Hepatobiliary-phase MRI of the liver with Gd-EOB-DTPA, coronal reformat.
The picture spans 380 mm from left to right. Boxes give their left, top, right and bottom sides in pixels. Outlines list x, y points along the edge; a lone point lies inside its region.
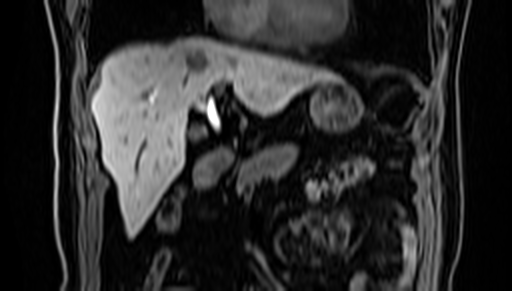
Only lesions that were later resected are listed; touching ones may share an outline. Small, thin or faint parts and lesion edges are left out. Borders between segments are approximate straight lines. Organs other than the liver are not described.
Segment II occupies outline (232, 49) (251, 49) (253, 53) (269, 53) (271, 57) (285, 57) (287, 61) (297, 61) (299, 65) (319, 65) (321, 69) (329, 69) (331, 73) (335, 73) (339, 79) (317, 80) (314, 84) (235, 84) (228, 80) (232, 71). Segment III occupies outline (236, 85) (305, 85) (305, 87) (295, 92) (282, 108) (279, 108) (276, 112) (267, 112) (264, 116) (262, 112) (255, 112) (252, 108) (249, 108) (240, 99) (236, 91). Segment IV is seen at outline (199, 36) (202, 40) (218, 40) (220, 44) (229, 45) (231, 71) (227, 80) (211, 84) (200, 96) (185, 106) (183, 133) (178, 126) (182, 120) (186, 99) (186, 77) (192, 71) (192, 57) (196, 51) (194, 41). Segment V: outline (94, 105) (183, 105) (181, 120) (177, 126) (185, 138) (183, 164) (165, 187) (149, 217) (131, 237) (120, 208) (118, 187) (104, 164) (102, 138) (94, 116). Segment VIII lies at outline (135, 40) (160, 40) (162, 44) (171, 44) (173, 40) (193, 41) (195, 51) (191, 57) (191, 71) (185, 77) (187, 83) (183, 104) (92, 103) (102, 79) (102, 65) (106, 57) (116, 49) (122, 49) (125, 44) (133, 44). The focal liver lesion occupies outline (182, 53) (203, 53) (211, 67) (206, 68) (204, 72) (197, 72) (195, 68) (187, 68) (182, 63), located in segment IV, partly also segment VIII, longest diameter 24 mm here, hypointense relative to the liver.